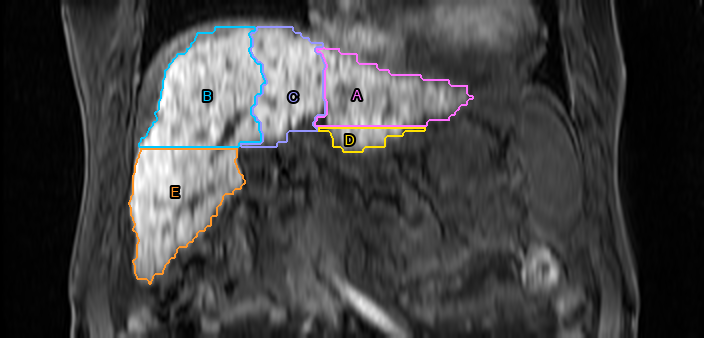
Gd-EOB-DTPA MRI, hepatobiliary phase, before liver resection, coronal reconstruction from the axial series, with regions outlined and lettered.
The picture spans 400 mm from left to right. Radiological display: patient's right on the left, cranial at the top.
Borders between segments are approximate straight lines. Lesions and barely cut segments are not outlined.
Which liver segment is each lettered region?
A: segment II
B: segment VIII
C: segment IV
D: segment III
E: segment V